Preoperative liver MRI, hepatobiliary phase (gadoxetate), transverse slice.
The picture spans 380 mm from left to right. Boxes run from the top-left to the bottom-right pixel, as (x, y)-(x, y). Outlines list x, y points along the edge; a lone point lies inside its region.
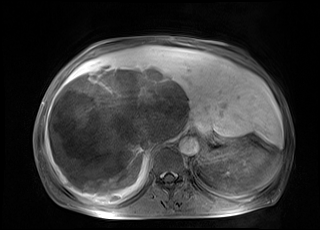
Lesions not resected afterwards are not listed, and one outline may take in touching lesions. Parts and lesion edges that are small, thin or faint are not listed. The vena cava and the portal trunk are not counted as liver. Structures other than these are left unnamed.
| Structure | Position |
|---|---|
| liver | outline (141, 45) (174, 46) (208, 53) (256, 74) (278, 104) (284, 147) (266, 141) (255, 131) (227, 136) (214, 129) (204, 133) (191, 124) (179, 136) (162, 142) (150, 152) (142, 180) (123, 198) (94, 202) (75, 193) (62, 182) (50, 163) (46, 146) (50, 101) (76, 67) (99, 56) |
| spleen | outline (250, 142) (261, 147) (267, 152) (280, 157) (280, 161) (270, 177) (257, 187) (241, 193) (225, 193) (212, 186) (210, 183) (204, 179) (198, 166) (208, 166) (227, 161) (242, 151) |
| lesion | outline (105, 64) (121, 69) (152, 65) (171, 76) (189, 100) (184, 129) (145, 155) (136, 182) (123, 188) (121, 197) (113, 202) (98, 201) (67, 187) (66, 179) (52, 159) (48, 137) (48, 114) (61, 88) (79, 75) (93, 72); 181 mm across on this slice; hypointense relative to the liver |